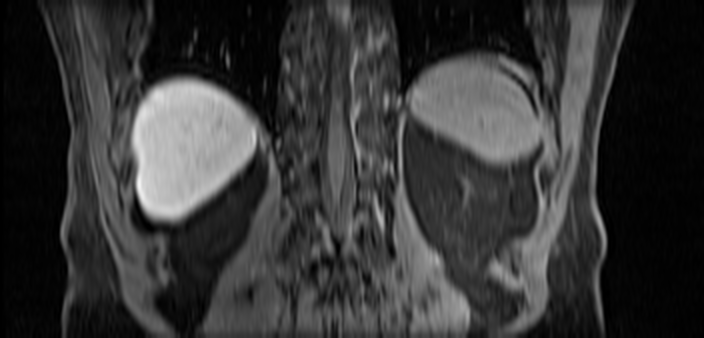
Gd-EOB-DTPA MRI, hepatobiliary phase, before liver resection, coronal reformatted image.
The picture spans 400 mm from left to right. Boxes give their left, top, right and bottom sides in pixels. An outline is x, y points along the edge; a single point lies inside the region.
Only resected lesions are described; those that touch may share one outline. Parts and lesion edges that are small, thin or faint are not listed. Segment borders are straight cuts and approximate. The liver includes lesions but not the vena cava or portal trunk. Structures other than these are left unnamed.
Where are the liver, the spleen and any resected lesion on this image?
The liver is seen at outline (171, 79) (198, 79) (201, 85) (213, 85) (223, 95) (230, 95) (251, 117) (255, 141) (249, 157) (215, 194) (209, 194) (184, 216) (151, 216) (138, 194) (134, 128) (140, 107) (156, 85) (168, 85). The spleen lies at outline (457, 58) (472, 58) (487, 69) (498, 69) (517, 85) (513, 93) (525, 96) (531, 120) (537, 122) (533, 130) (539, 135) (523, 157) (487, 163) (420, 120) (416, 109) (420, 80) (431, 69) (440, 69).